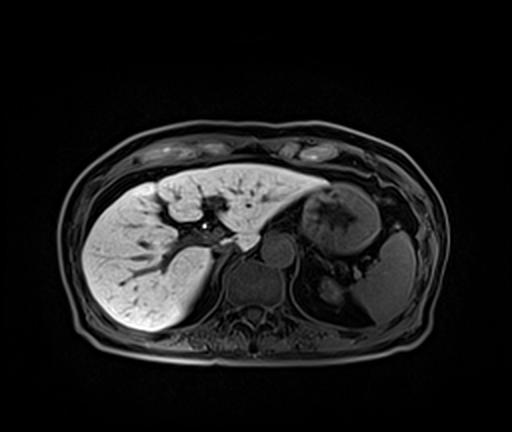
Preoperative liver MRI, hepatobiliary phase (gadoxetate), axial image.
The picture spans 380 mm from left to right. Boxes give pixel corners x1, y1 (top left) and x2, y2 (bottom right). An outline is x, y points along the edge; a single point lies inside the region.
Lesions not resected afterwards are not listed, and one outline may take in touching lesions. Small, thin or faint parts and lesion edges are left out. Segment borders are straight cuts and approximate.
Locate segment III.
Outline 224,164 275,166 319,178 323,183 300,193 282,205 259,229 242,227 234,231 222,221 222,214 228,211 228,200 212,191 208,175 208,168.
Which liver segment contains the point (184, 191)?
Segment IV.
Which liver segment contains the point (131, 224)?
Segment V.
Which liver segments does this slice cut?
Segments I, III, IV, V and VI.
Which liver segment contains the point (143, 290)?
Segment VI.